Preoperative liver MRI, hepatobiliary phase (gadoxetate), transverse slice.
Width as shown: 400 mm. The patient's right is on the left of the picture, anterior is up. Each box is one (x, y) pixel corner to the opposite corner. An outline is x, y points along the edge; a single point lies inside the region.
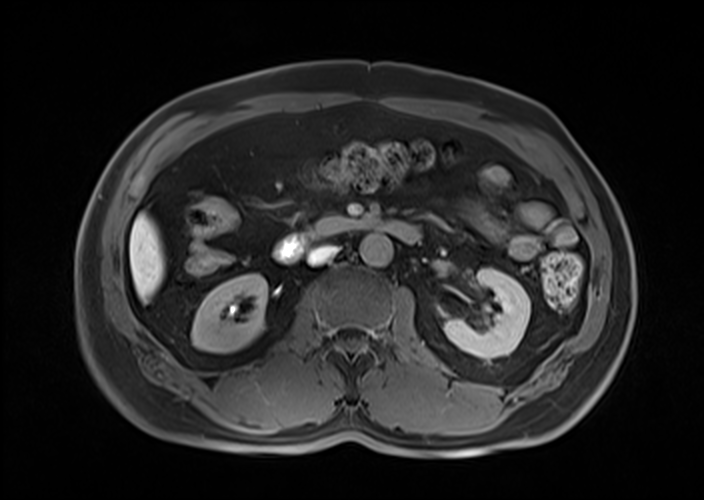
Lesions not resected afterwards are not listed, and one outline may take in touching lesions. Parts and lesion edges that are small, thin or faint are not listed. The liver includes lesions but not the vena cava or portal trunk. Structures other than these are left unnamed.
The liver lies at outline 140,212 147,212 153,220 163,250 161,281 147,299 138,297 130,273 130,232. The right paraspinal muscle group (erector spinae) is seen at outline 284,358 327,364 339,374 341,391 323,419 262,427 234,421 212,405 210,392 216,384 257,372. Left paraspinal muscle group (erector spinae): outline 392,362 425,368 443,376 450,384 457,382 485,388 495,394 499,404 497,411 479,427 447,433 404,429 382,421 372,415 362,399 360,378 368,368 383,368.
No resected lesion lies on this slice.